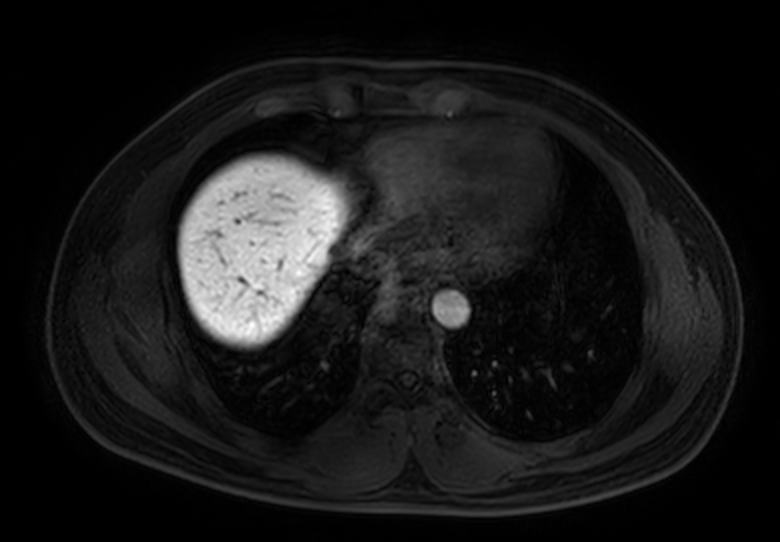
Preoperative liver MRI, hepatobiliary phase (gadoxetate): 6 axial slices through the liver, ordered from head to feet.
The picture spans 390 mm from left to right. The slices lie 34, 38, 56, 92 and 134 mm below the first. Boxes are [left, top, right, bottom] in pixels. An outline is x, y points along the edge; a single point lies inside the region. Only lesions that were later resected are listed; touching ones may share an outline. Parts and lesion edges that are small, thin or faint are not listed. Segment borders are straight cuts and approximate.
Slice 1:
Seen here: S2, S4, S7 and S8.
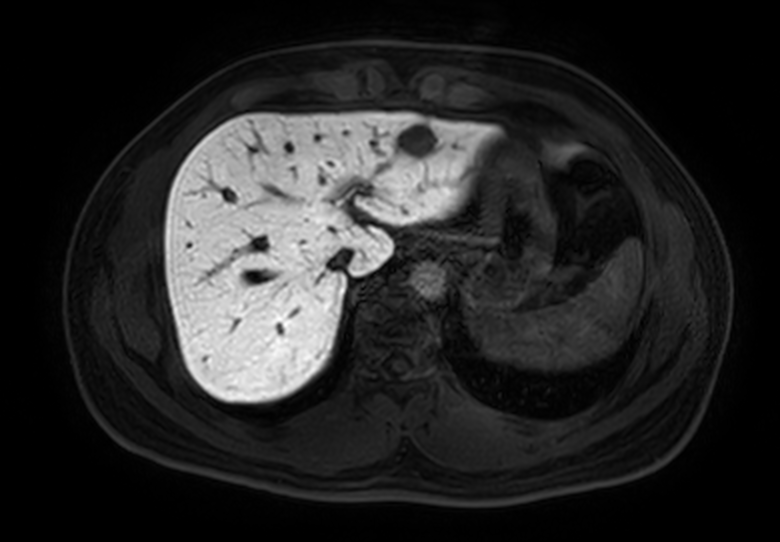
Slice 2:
Seen here: S1, S2, S4, S7 and S8. Lesion at [398, 122, 435, 157], in S2, measuring 20 mm on this slice, hypointense relative to the liver.
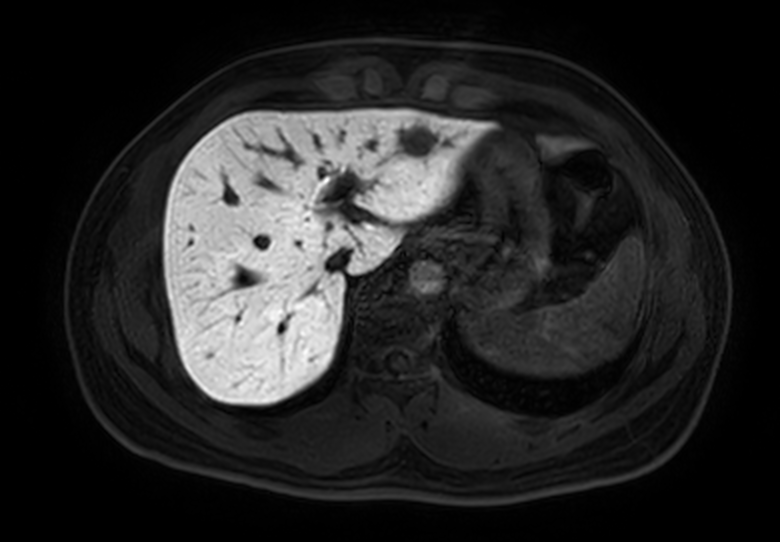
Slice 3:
Seen here: S1, S2, S4, S7 and S8. Lesion at [400, 126, 435, 157], in S2, measuring 19 mm on this slice, hypointense to the surrounding liver.
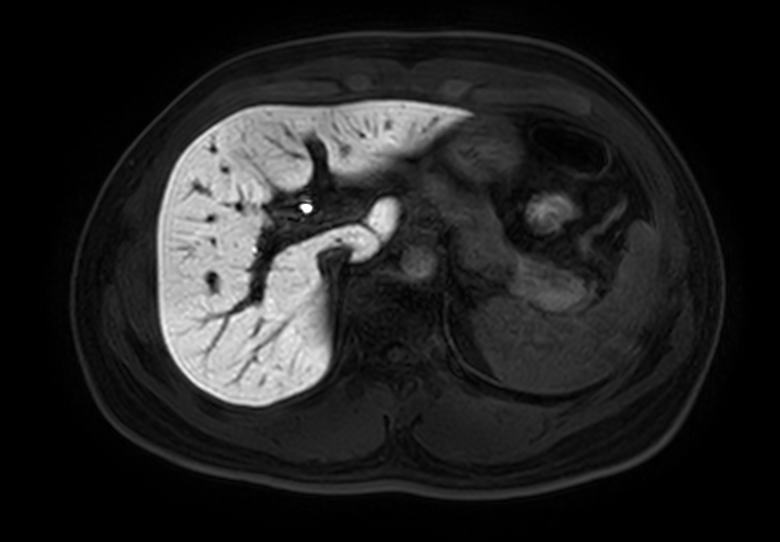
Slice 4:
Seen here: S1, S3, S4, S5 and S6.
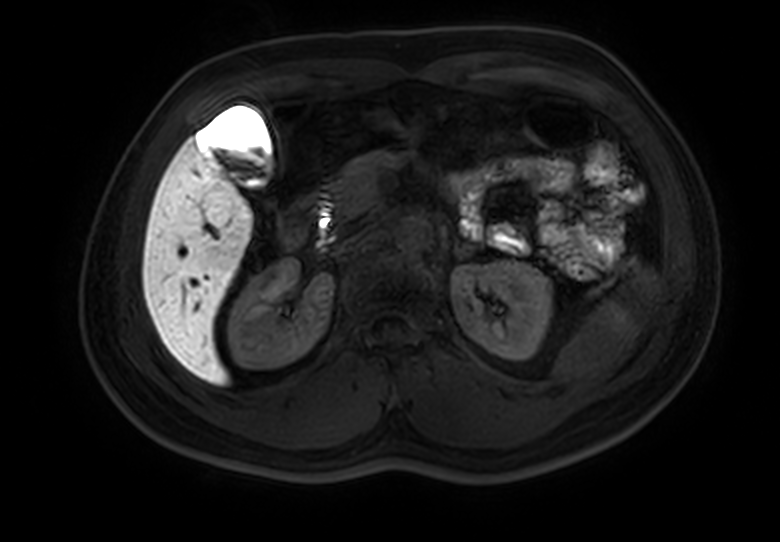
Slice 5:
Seen here: S5 and S6.
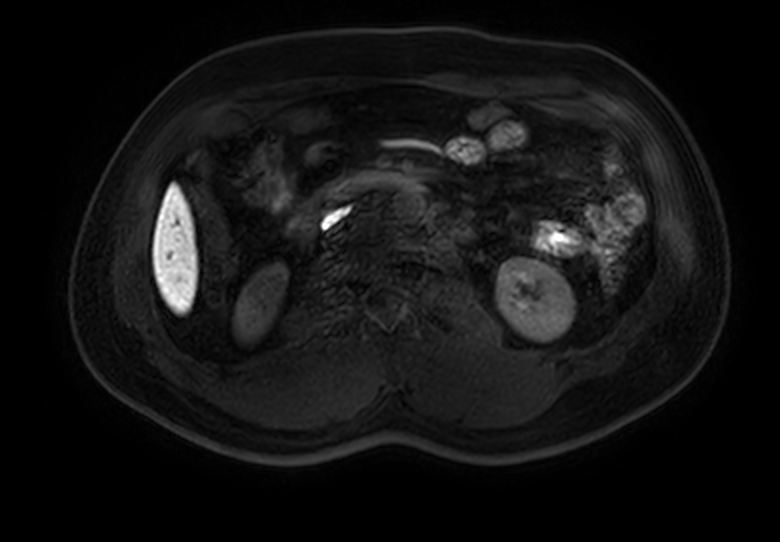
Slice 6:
Seen here: the liver.
Impression: lesion in S2, up to 20 mm across; later resected. Pathology after resection: primary intrahepatic bile duct lymphoepithelioma-like carcinoma. Non-tumoral liver on pathology: fibrosis or cirrhosis.